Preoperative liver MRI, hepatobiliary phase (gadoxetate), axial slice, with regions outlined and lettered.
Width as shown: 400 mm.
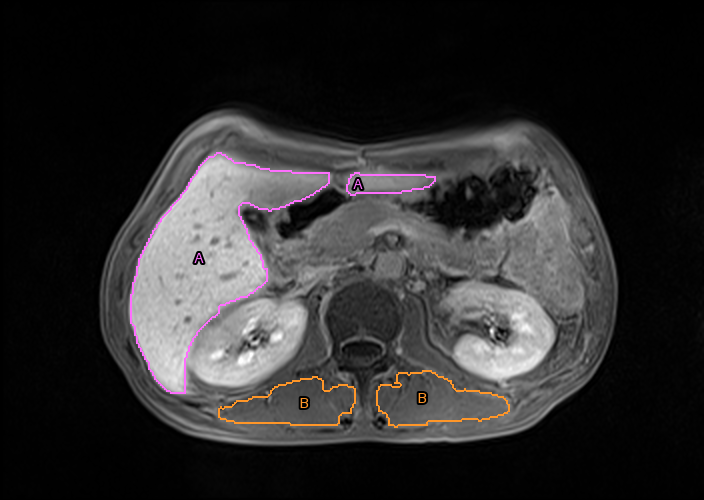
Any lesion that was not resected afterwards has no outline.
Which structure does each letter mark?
A: liver
B: paraspinal musculature